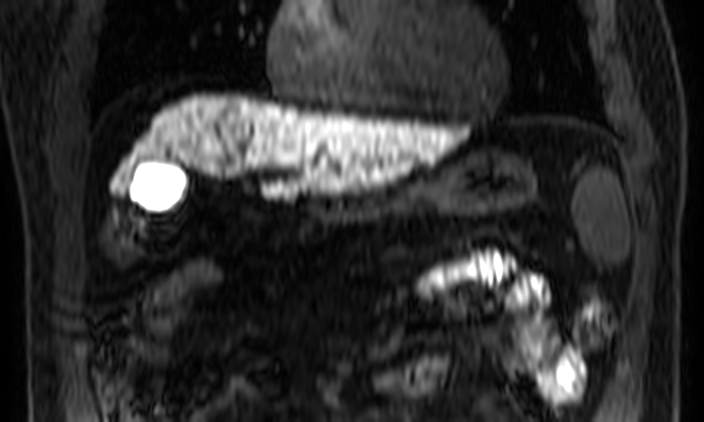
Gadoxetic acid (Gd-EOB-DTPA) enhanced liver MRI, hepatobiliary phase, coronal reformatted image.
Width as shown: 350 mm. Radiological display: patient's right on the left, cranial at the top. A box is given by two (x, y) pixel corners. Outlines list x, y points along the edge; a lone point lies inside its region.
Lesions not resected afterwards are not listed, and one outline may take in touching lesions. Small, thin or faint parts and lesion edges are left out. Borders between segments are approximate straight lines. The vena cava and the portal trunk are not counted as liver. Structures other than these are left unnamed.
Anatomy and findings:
- Liver: (106, 96)-(471, 196)
- Spleen: (572, 169)-(629, 260)